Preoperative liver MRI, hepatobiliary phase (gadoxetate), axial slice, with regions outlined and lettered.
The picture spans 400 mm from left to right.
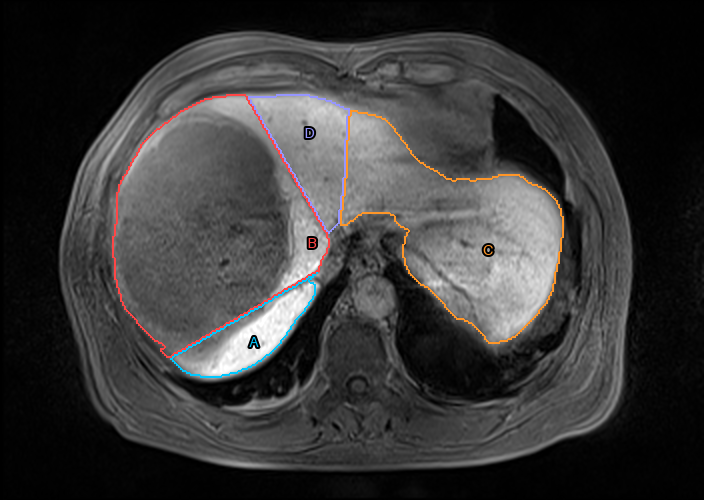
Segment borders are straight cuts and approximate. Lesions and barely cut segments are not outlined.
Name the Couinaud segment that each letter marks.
A: Couinaud segment VII
B: Couinaud segment VIII
C: Couinaud segment II
D: Couinaud segment IV